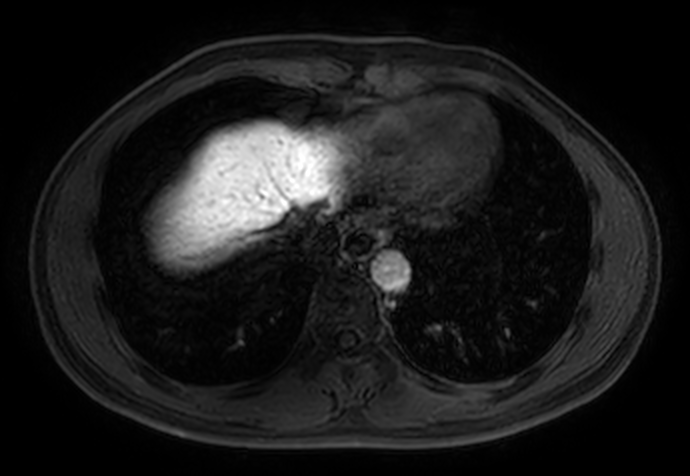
Liver MRI in the hepatobiliary phase after gadoxetic acid, transverse slice.
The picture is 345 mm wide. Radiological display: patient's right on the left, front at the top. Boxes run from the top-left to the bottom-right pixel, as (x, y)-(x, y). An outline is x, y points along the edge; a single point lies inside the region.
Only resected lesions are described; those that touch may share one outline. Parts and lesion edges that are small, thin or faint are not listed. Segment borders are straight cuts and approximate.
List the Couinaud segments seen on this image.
Segments II, IV, VII and VIII.
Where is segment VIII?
Outline (214, 138) (277, 194) (287, 204) (285, 209) (273, 223) (239, 235) (156, 241) (152, 222) (160, 200) (188, 173) (194, 158).
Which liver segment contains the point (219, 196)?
Segment VIII.